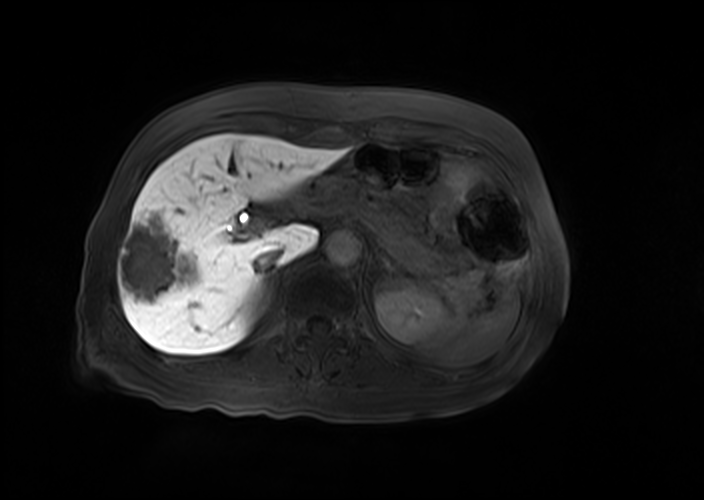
Gd-EOB-DTPA MRI, hepatobiliary phase, before liver resection, transverse slice.
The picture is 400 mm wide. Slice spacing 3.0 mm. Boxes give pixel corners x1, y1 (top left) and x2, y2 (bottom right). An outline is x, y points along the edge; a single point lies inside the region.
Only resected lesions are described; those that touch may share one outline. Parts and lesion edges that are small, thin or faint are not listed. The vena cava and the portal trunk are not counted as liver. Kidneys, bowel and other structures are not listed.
Liver: x1=118 y1=134 x2=349 y2=353. The spleen lies at outline 508,310 515,312 515,319 511,324 511,329 497,347 494,347 483,357 472,357 471,359 454,359 452,357 454,352 461,348 474,334 493,324. Hepatic lesion: x1=120 y1=212 x2=199 y2=303, 54 mm across on this slice, hypointense to the surrounding liver.